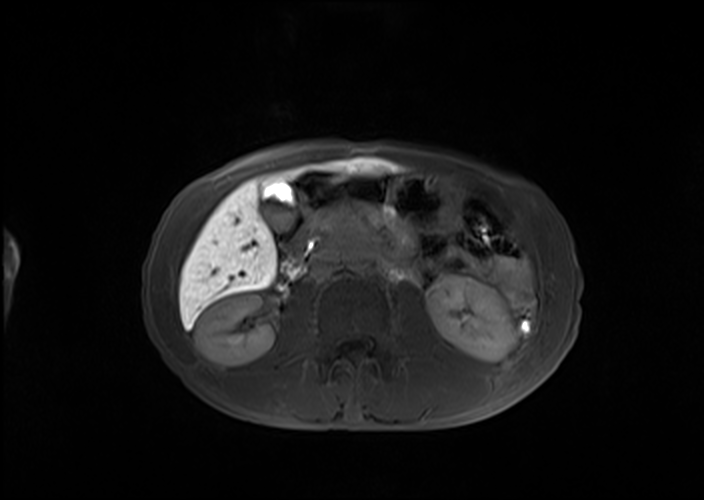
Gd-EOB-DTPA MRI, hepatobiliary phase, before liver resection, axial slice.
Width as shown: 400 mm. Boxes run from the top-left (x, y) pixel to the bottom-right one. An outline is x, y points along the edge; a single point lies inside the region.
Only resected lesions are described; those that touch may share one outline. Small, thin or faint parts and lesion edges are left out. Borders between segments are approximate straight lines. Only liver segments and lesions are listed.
Findings:
- Segment III: outline 352,160 387,160 388,162 395,164 399,169 388,169 387,171 342,171 341,169 330,169 324,165 333,164 334,162 351,162
- Segment V: outline 250,180 259,180 257,209 275,236 277,265 190,253 210,214 228,194
- Segment VI: outline 192,254 275,264 275,273 267,287 214,299 195,316 191,327 186,327 180,317 180,272 184,260